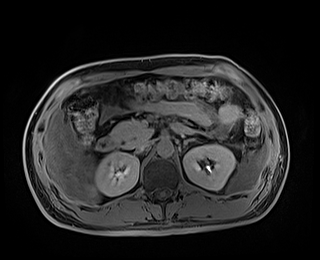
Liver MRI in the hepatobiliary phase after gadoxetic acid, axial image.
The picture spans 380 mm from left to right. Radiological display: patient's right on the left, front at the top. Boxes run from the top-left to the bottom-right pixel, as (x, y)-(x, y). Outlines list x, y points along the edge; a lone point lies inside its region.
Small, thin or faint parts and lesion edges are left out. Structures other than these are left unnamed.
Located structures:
- Spleen: outline (254, 149) (255, 149) (255, 151) (250, 156) (249, 159) (245, 164) (242, 171) (233, 181) (231, 186) (226, 193) (225, 190) (227, 188) (230, 180) (231, 180) (238, 173) (238, 167) (242, 161) (245, 154) (248, 153)
- Right back muscle group (paraspinal): outline (126, 201) (135, 203) (141, 201) (145, 205) (156, 206) (160, 210) (160, 218) (158, 219) (151, 214) (151, 219) (142, 222) (121, 225) (105, 225) (88, 222) (79, 215) (81, 210) (90, 213) (98, 212)
- Left back muscle group (paraspinal): outline (192, 195) (196, 195) (216, 203) (227, 203) (241, 198) (246, 198) (249, 201) (249, 206) (238, 216) (220, 219) (194, 219) (192, 216) (177, 218) (176, 212) (168, 216) (169, 205) (181, 203)